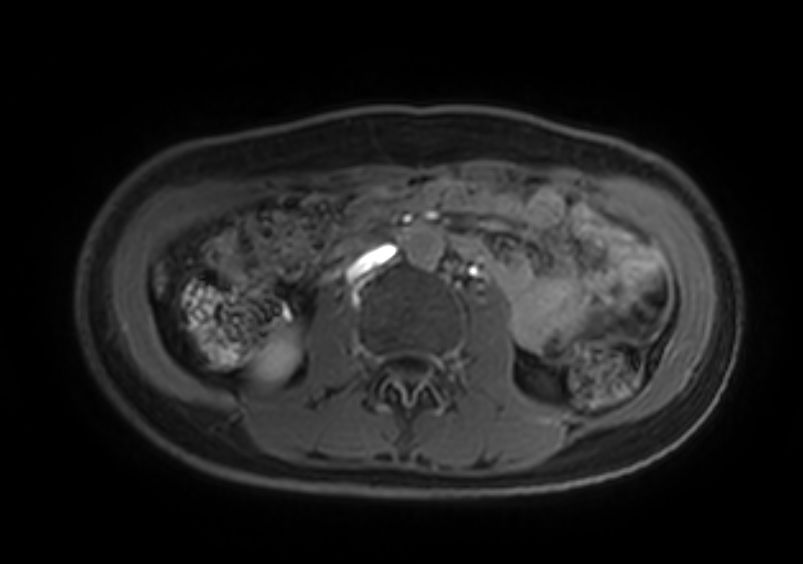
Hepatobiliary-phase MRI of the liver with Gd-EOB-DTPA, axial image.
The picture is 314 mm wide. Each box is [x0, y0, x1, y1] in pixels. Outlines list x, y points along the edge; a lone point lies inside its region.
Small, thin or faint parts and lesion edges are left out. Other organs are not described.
{"right paraspinal musculature": "[243, 385, 398, 460]", "left paraspinal musculature": "[413, 388, 566, 469]"}